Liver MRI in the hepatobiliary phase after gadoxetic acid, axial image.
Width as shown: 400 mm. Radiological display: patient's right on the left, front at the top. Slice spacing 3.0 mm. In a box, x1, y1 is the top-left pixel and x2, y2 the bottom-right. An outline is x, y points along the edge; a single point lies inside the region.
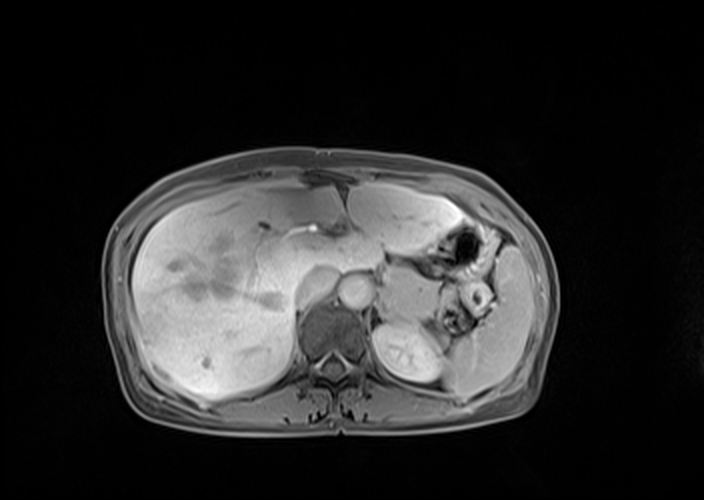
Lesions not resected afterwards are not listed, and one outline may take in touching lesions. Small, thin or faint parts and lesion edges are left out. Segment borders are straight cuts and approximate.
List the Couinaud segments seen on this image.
Couinaud segments I, III, IV, VII and VIII.
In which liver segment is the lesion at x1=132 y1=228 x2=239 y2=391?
Couinaud segment VII, extending into Couinaud segment VIII.
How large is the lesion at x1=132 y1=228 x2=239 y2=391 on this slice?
About 94 mm.
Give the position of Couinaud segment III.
Outline 364,182 397,184 422,194 443,196 463,210 463,219 449,233 430,243 421,255 388,253 364,237 350,217 348,194 352,186 361,186.
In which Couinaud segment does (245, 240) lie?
Couinaud segment VIII.